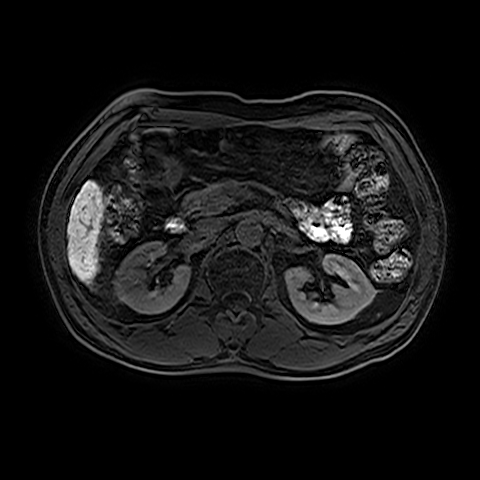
Gd-EOB-DTPA MRI, hepatobiliary phase, before liver resection, transverse slice.
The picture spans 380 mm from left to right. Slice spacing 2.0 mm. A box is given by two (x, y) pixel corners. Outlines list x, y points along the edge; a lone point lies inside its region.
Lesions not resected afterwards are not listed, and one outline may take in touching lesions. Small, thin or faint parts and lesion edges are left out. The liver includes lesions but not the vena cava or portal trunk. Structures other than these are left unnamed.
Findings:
- Liver: outline (88, 181) (97, 186) (102, 205) (94, 245) (96, 270) (88, 283) (73, 270) (68, 248) (71, 209) (82, 187)
- Right back muscle group (paraspinal): outline (187, 313) (207, 317) (211, 323) (223, 320) (228, 323) (231, 332) (225, 340) (220, 335) (218, 337) (220, 348) (214, 354) (171, 359) (159, 358) (133, 349) (134, 336) (149, 331) (167, 332)
- Left back muscle group (paraspinal): outline (278, 316) (293, 323) (309, 338) (336, 345) (341, 352) (340, 356) (319, 366) (305, 367) (283, 366) (271, 359) (253, 356) (246, 348) (252, 340) (240, 339) (238, 329) (247, 320) (255, 325) (263, 325) (264, 317) (277, 319)
This slice passes through no resected lesion.